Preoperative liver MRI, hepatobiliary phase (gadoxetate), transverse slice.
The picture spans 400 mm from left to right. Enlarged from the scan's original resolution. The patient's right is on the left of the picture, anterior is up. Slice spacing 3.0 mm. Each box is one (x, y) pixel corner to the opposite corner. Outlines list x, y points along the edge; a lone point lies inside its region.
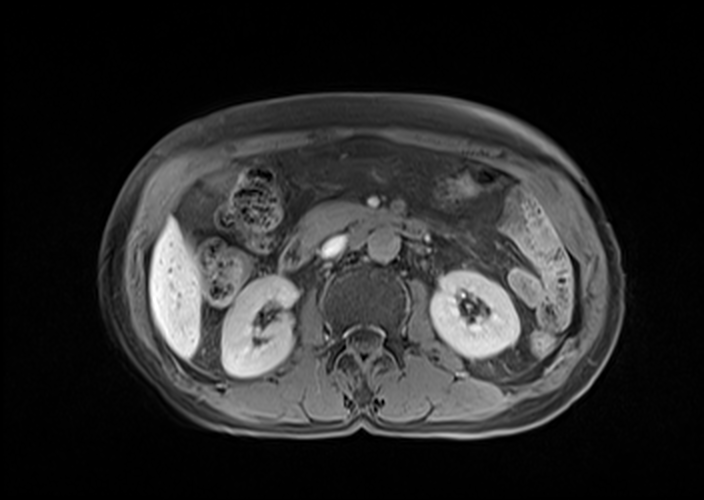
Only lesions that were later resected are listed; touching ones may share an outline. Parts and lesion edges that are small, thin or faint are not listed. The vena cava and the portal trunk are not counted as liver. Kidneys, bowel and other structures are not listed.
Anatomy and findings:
- Liver: outline 170,220 177,224 197,268 199,339 191,359 184,359 168,343 152,307 150,282 154,252
- Right paraspinal muscle group: outline 308,360 323,362 326,372 337,368 351,376 353,387 351,395 343,400 343,417 325,421 282,421 240,413 226,403 226,394 230,390 275,384
- Left paraspinal muscle group: outline 408,356 429,362 454,382 489,386 497,390 499,401 479,415 459,419 384,419 378,413 382,404 368,383 370,376 376,368 401,368
This slice passes through no resected lesion.